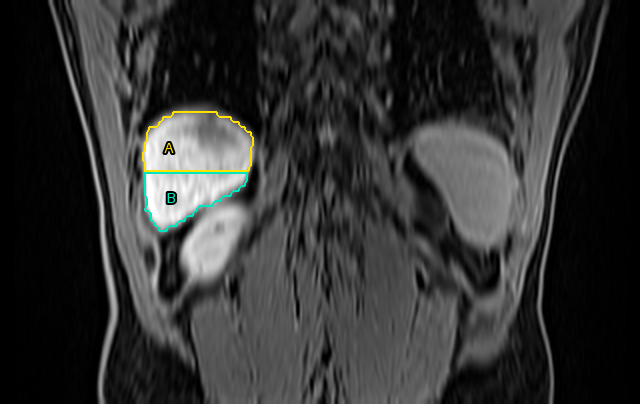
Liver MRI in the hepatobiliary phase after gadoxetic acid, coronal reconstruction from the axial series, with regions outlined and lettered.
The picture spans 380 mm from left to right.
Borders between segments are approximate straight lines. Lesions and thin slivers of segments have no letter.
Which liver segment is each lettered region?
A: segment VII (right posterior section, superior)
B: segment VI (right posterior section, inferior)